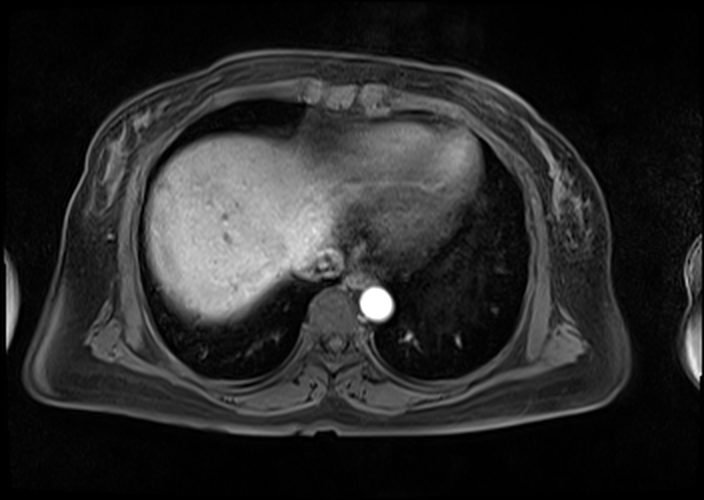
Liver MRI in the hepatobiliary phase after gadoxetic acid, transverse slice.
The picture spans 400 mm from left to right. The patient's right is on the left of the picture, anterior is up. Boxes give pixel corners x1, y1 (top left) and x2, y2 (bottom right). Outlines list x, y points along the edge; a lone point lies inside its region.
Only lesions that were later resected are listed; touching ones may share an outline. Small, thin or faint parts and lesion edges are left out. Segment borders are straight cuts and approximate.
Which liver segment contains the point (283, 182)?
Segment IV.
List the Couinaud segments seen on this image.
Segments IV, VII and VIII.
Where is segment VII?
Outline 274,278 281,279 235,315 204,315 172,295 176,292.
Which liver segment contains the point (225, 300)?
Segment VII.
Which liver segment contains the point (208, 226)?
Segment VIII.